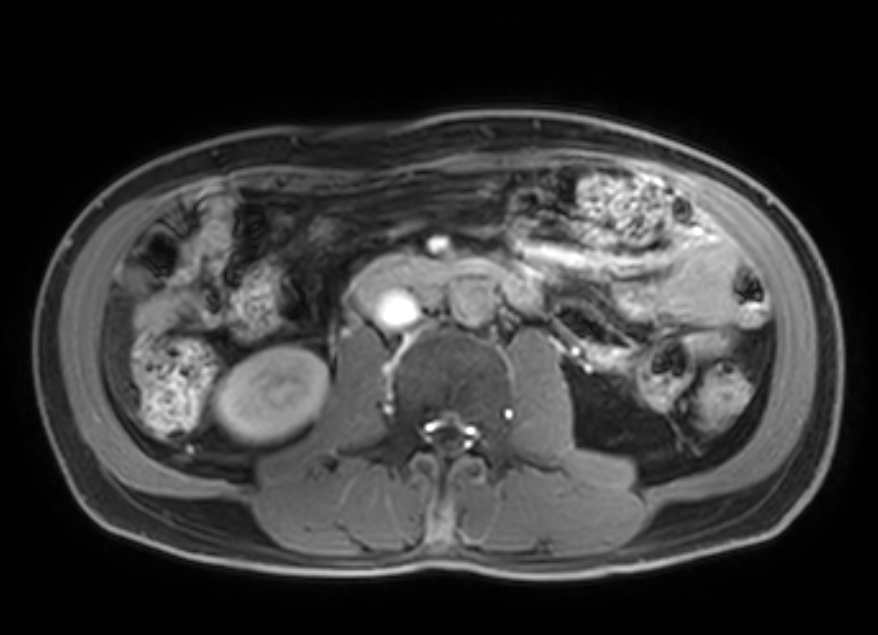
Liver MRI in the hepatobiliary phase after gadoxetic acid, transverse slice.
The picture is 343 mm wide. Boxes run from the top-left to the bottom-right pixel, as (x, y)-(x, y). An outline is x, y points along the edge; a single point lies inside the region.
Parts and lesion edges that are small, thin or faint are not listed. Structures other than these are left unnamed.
The right back muscle group (paraspinal) lies at outline (343, 459) (385, 463) (394, 480) (427, 477) (428, 498) (412, 541) (384, 553) (301, 551) (281, 544) (256, 520) (253, 502) (273, 484) (314, 461) (333, 474). Left back muscle group (paraspinal): outline (524, 464) (637, 495) (642, 522) (633, 538) (594, 555) (474, 546) (462, 537) (470, 483) (486, 479) (491, 484).